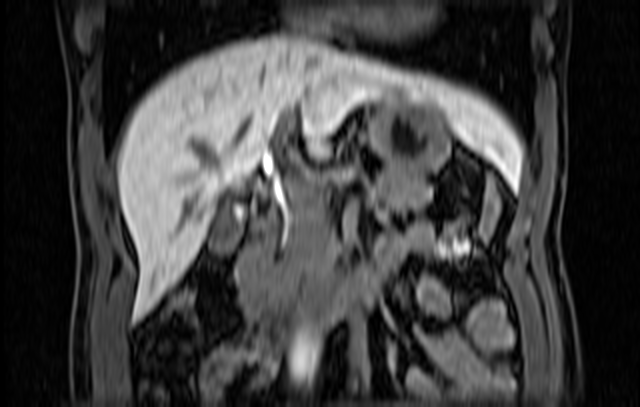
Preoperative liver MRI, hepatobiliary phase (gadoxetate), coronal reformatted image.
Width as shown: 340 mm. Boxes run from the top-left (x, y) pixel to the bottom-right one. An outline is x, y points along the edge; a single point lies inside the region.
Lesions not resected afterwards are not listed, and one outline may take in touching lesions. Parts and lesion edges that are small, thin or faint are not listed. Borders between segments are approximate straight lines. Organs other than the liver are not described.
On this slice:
- Segment I: outline 315,136 325,136 325,145 329,148 326,157 315,157 308,151 306,141 312,141
- Segment II: outline 310,45 330,45 343,57 369,57 387,68 402,68 404,73 444,79 456,90 474,90 501,117 447,118 432,106 359,101 342,118 304,118
- Segment III: outline 304,119 339,119 339,122 330,135 315,135 312,140 306,140 and outline 501,118 505,120 519,148 516,191 512,190 508,176 502,173 500,165 481,152 478,146 471,146 468,140 458,134 452,122 452,119
- Segment IV: outline 260,40 308,40 309,77 301,106 294,112 281,114 273,125 267,151 250,169 250,148 260,105
- Segment V: outline 121,164 249,164 249,173 242,180 219,193 197,252 177,281 163,289 144,316 134,315 140,261 122,207 118,185
- Segment VIII: outline 239,40 259,40 261,52 259,105 249,163 122,163 122,148 136,108 148,91 192,57 206,57 219,45 236,45
This slice passes through no resected lesion.